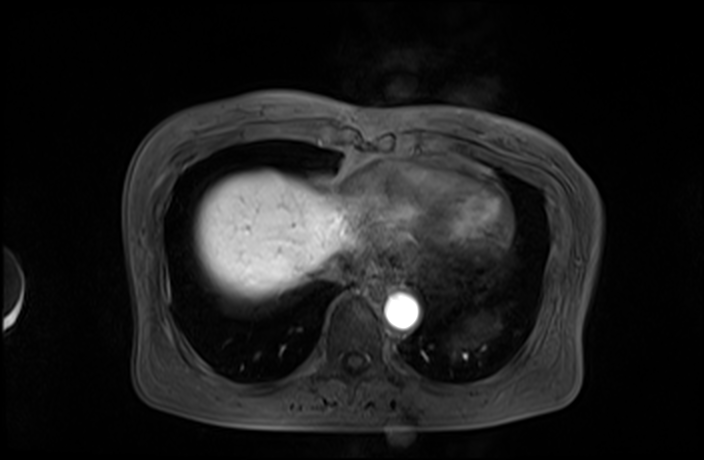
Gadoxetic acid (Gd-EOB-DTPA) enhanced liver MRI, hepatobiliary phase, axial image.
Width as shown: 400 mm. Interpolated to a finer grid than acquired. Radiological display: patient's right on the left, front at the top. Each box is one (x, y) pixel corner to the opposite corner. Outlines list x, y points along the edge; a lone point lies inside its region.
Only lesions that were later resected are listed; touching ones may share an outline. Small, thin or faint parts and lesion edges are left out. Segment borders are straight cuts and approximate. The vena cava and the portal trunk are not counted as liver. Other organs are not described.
{"liver": "(196, 170) to (349, 299)"}
No lesion that was later resected is cut by this slice.